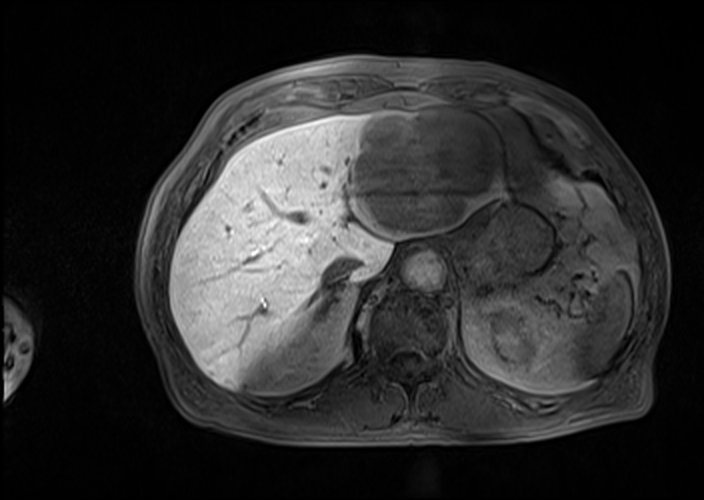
Gadoxetic acid (Gd-EOB-DTPA) enhanced liver MRI, hepatobiliary phase, axial image.
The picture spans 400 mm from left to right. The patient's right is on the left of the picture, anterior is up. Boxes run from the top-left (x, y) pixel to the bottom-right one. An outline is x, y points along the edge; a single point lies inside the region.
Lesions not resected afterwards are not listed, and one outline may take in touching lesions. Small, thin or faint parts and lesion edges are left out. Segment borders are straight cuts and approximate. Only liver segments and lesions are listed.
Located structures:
- Couinaud segment I: (359, 244)
- Couinaud segment II: (410, 174)
- Couinaud segment IV: (303, 166)
- Couinaud segment VII: (227, 316)
- Couinaud segment VIII: (239, 222)
- Focal liver lesion: (356, 110) to (503, 235); located in Couinaud segment II; measuring 89 mm on this slice; hypointense relative to the liver